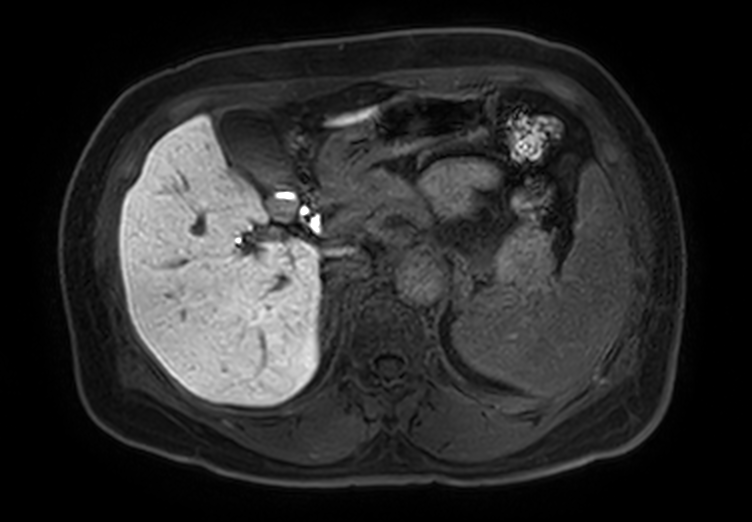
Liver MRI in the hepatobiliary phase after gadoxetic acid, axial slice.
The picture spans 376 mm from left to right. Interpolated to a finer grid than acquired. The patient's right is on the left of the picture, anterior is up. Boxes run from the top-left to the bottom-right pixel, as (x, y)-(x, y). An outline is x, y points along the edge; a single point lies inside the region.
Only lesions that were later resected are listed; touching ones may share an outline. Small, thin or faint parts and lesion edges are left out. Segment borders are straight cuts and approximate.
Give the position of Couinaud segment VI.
(122, 274)-(319, 405).
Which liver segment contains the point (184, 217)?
Couinaud segment V.
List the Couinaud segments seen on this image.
Couinaud segments V and VI.
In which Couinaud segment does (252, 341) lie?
Couinaud segment VI.